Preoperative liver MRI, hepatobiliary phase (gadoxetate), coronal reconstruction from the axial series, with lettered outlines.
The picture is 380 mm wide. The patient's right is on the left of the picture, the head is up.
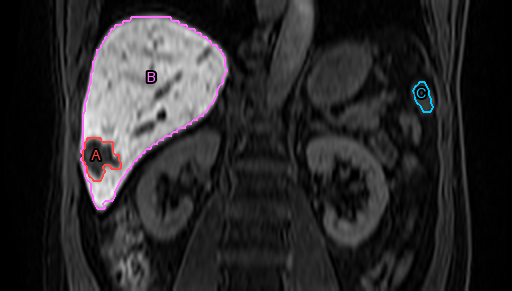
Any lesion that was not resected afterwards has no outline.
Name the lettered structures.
A: liver lesion (later resected)
B: liver
C: spleen